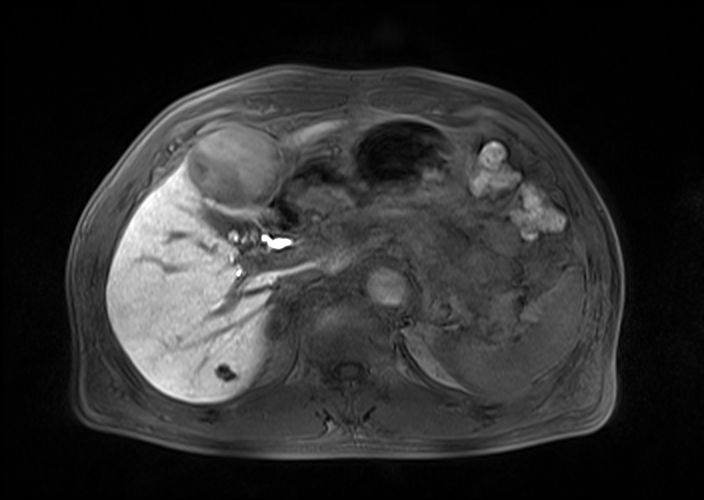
Liver MRI in the hepatobiliary phase after gadoxetic acid, axial image.
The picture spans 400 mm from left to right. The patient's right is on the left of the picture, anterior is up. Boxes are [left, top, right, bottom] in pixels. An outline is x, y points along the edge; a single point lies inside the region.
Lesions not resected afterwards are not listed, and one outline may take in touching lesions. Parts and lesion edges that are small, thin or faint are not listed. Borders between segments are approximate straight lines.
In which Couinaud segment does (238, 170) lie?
Segment 4.
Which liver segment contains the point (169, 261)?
Segment 5.
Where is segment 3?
(303, 135).
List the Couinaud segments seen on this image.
Segments 3, 4, 5 and 6.
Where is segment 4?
[160, 126, 283, 219].
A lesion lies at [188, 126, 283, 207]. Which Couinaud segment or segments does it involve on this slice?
Segment 4.
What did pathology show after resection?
Hepatocellular carcinoma.